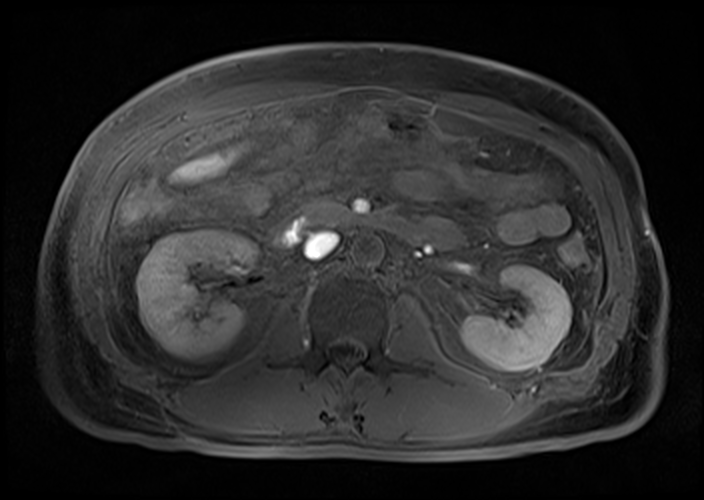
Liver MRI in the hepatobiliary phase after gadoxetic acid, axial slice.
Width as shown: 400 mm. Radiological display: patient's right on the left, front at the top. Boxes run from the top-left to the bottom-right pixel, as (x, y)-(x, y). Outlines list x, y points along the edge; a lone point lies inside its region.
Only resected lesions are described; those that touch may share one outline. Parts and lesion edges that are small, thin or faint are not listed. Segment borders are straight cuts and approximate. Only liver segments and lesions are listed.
Segment VI (right posterior section, inferior) occupies outline (230, 146) (241, 148) (243, 155) (229, 166) (227, 175) (206, 179) (199, 183) (193, 181) (168, 183) (170, 174) (186, 162) (206, 154) (225, 150).
No lesion that was later resected is cut by this slice.